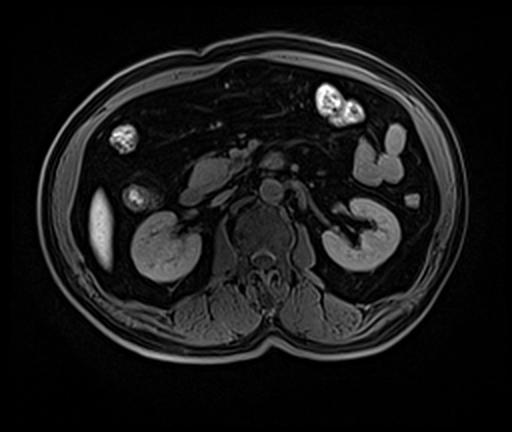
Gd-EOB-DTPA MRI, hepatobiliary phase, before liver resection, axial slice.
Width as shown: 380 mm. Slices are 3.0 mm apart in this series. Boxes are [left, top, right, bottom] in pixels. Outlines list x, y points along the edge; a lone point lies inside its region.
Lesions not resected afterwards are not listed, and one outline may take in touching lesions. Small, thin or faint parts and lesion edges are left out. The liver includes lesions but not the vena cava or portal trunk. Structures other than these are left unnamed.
Liver: [90, 188, 113, 269]. Right paraspinal musculature: [174, 286, 263, 341]. The left paraspinal musculature lies at [274, 280, 361, 339].
This slice passes through no resected lesion.